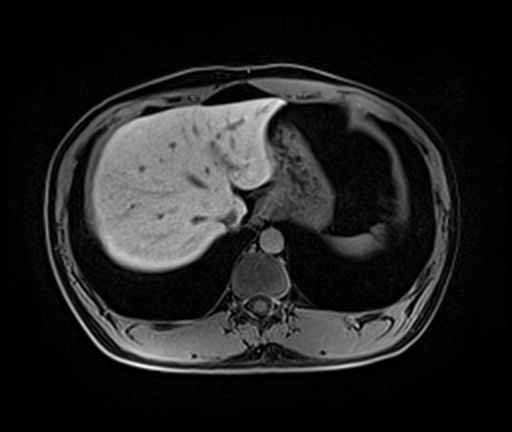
Gd-EOB-DTPA MRI, hepatobiliary phase, before liver resection, transverse slice.
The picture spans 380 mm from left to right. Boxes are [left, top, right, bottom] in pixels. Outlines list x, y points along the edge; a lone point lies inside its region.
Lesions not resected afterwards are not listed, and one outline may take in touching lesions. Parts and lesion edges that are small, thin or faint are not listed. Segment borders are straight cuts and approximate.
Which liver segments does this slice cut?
Segments I, II, IV, VII and VIII.
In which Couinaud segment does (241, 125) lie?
Segment II.
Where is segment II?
Outline 260,98 281,100 281,105 267,118 263,128 263,143 271,162 271,173 257,187 242,189 232,181 214,106.
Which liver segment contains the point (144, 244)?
Segment VII.
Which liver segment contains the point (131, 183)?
Segment VIII.